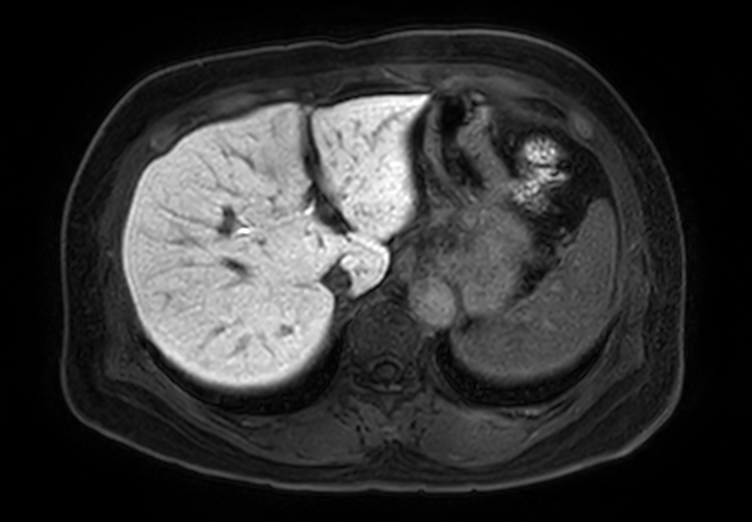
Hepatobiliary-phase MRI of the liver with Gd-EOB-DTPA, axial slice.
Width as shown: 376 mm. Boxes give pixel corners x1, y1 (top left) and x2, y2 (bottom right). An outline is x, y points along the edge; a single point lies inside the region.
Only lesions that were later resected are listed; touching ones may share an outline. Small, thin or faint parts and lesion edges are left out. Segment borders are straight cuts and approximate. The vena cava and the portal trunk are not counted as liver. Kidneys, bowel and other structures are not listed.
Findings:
- Liver: outline 370,96 423,96 403,134 411,205 381,240 381,279 354,293 350,274 328,265 319,278 333,298 325,333 279,381 226,385 178,365 144,327 124,269 124,230 144,170 196,130 295,104 305,120 305,205 326,230 351,232 326,183 312,116
- Spleen: outline 596,200 607,204 613,216 613,275 605,317 593,339 563,367 547,373 492,375 464,363 456,351 456,336 510,312 527,310 552,285 584,214
No resected lesion lies on this slice.